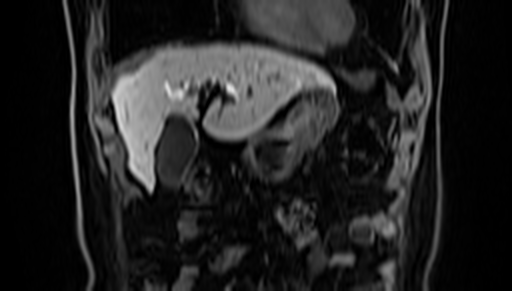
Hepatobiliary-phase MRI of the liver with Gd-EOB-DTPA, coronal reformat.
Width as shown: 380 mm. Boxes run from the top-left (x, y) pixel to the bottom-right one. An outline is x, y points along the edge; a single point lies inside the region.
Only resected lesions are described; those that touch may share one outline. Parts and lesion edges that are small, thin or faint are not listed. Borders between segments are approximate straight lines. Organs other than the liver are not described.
{"segment II": "outline 231,44 260,44 263,49 279,49 281,53 303,57 305,61 311,61 313,65 323,69 331,83 223,84 220,77 224,77 234,67", "segment III": "outline 226,85 317,87 301,88 281,104 261,128 249,132 247,136 235,136 230,140 228,136 214,136 212,132 208,132 204,124 204,118 215,101 230,99", "segment IV": "outline 197,44 228,44 233,67 219,80 205,80 195,90 195,116 169,112 158,136 144,128 142,110 152,95 152,73 158,71 162,49 194,49", "segment V": "outline 116,105 145,105 141,110 143,128 157,134 153,150 152,189 149,189 130,168 130,154 120,132", "segment VIII": "outline 156,53 161,53 161,55 157,61 157,71 151,73 153,87 147,103 115,104 114,90 120,77 124,77 126,73 134,73 144,61 148,61"}
No resected lesion lies on this slice.